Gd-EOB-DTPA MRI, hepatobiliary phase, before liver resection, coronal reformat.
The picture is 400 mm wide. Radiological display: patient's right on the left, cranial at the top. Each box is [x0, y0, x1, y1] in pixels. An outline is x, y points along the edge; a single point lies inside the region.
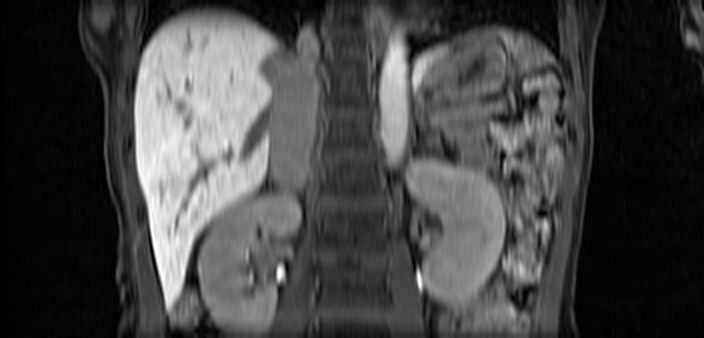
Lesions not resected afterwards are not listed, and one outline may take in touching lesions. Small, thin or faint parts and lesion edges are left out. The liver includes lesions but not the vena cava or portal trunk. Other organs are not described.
Liver: [134, 11, 277, 311].
No resected lesion lies on this slice.